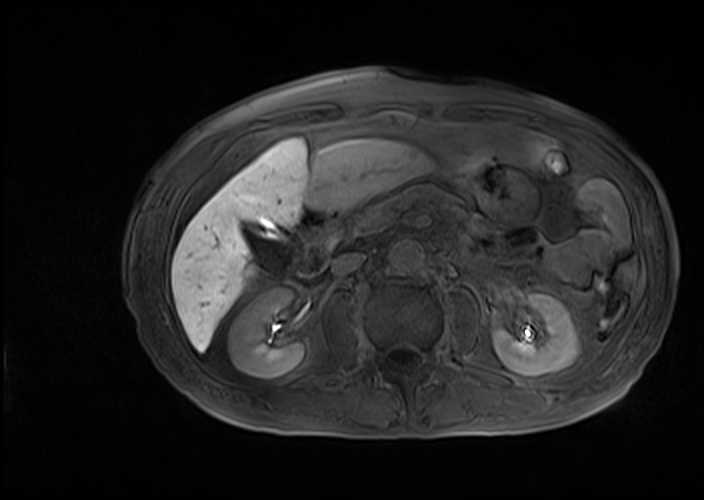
Preoperative liver MRI, hepatobiliary phase (gadoxetate), axial slice.
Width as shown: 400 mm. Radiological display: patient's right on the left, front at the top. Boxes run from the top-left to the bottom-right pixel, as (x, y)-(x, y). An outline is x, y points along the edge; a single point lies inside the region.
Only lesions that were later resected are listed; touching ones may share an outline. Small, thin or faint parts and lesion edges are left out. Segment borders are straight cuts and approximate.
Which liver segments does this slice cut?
Segments 3, 4, 5 and 6.
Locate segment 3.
Outline (348, 138) (387, 138) (409, 144) (435, 158) (441, 171) (384, 189) (347, 207) (326, 209) (314, 199) (314, 162) (320, 150).
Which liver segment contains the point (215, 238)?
Segment 5.
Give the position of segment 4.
Outline (298, 136) (305, 140) (311, 168) (311, 207) (297, 225) (286, 227) (276, 221) (240, 172) (247, 170) (276, 144).